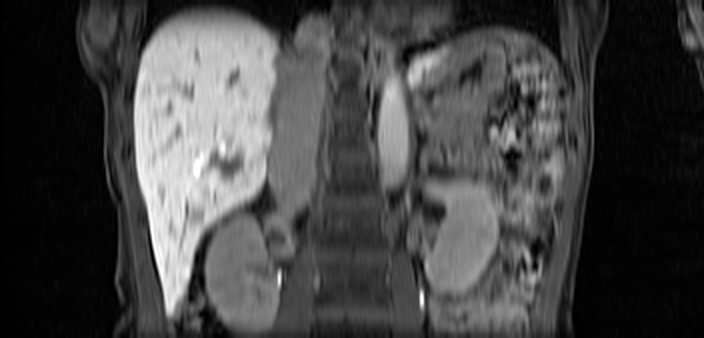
Preoperative liver MRI, hepatobiliary phase (gadoxetate), coronal reformatted image.
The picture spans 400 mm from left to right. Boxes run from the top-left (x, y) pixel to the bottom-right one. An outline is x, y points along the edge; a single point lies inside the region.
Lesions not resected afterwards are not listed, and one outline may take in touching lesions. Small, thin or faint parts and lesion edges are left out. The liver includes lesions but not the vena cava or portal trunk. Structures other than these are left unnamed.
{"liver": "outline 178,11 249,11 251,21 277,38 281,77 269,101 275,146 267,154 259,188 252,200 233,205 203,228 187,289 177,302 175,315 167,316 148,207 142,199 136,167 134,96 144,48 and point (431, 61)"}